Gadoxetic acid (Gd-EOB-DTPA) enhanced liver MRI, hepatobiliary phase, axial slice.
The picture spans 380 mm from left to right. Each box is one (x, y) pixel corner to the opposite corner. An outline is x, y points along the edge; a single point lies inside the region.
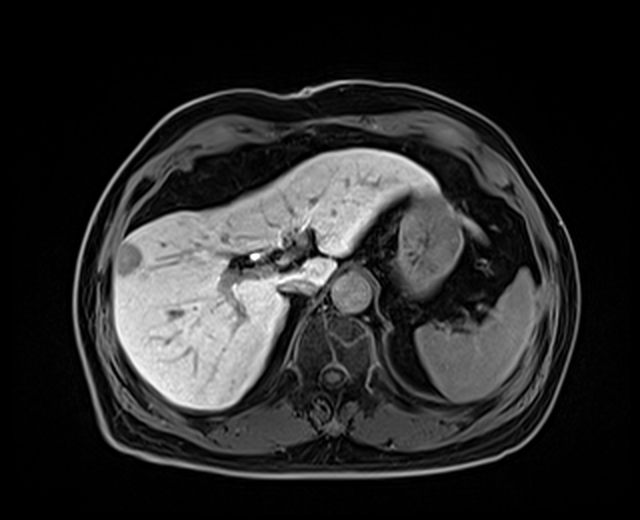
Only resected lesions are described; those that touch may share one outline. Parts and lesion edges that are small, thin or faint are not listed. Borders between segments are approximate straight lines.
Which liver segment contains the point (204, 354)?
S6.
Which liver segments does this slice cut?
S1, S2, S4, S5 and S6.
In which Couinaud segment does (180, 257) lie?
S5.
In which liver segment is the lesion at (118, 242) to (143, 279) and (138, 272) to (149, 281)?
S5.
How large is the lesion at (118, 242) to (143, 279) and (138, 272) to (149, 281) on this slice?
About 23 mm (largest piece).
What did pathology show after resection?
Hepatocellular carcinoma.